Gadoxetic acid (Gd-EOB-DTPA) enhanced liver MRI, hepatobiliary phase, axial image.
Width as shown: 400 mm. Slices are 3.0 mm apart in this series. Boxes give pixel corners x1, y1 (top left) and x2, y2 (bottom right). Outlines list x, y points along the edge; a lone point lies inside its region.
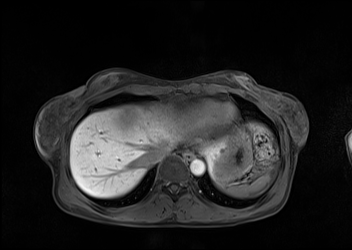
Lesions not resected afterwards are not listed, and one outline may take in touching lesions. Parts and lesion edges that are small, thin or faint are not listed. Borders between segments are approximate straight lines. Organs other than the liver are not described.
Segment II lies at (173, 123) and (214, 153). Segment IV: (140, 126). Segment VII is seen at (118, 184). Segment VIII lies at (90, 160). The liver lesion occupies x1=119 y1=109 x2=143 y2=130, located in segment IV, measuring 29 mm on this slice.